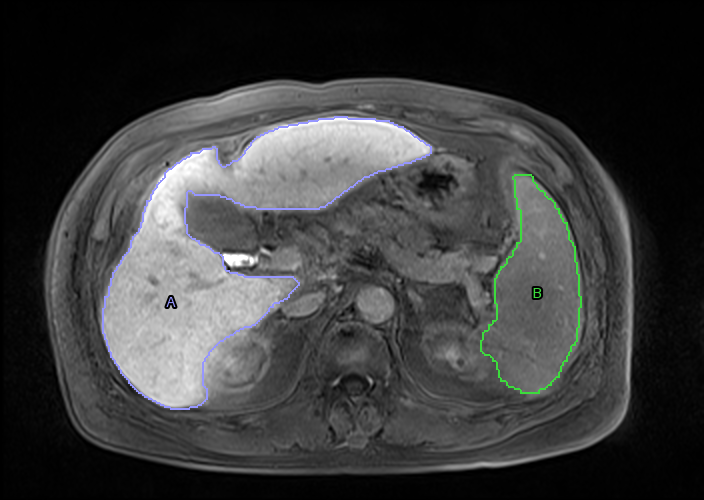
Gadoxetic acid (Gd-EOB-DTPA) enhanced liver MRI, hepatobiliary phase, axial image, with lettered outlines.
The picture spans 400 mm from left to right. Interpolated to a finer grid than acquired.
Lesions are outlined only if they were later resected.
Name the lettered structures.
A: liver
B: spleen